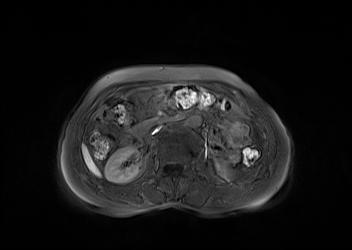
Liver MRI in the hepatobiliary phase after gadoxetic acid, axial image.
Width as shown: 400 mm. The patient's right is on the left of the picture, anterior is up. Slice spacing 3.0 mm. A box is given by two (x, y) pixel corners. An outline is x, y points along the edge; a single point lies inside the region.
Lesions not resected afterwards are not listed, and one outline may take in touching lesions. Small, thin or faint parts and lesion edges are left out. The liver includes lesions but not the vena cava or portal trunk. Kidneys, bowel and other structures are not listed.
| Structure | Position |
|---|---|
| liver | outline (82, 144) (83, 144) (87, 148) (87, 150) (90, 155) (90, 157) (92, 159) (94, 164) (98, 168) (98, 170) (99, 171) (99, 176) (97, 176) (97, 175) (94, 172) (93, 172) (92, 170) (86, 164) (84, 156) (82, 153) |
| right paraspinal muscle group | (128, 195) |
| left paraspinal muscle group | (196, 191) |
No resected lesion lies on this slice.